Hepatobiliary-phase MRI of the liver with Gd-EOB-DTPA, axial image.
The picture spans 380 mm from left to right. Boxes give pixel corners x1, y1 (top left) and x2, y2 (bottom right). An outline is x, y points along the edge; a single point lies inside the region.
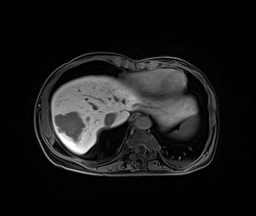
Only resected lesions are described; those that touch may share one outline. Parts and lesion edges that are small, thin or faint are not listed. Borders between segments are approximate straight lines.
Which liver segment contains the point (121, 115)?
Segment I (caudate lobe).
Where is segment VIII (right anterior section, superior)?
Outline 89,76 95,76 98,79 120,109 104,114 61,86 73,80.
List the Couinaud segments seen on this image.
Segments I, II, IV, VII and VIII.
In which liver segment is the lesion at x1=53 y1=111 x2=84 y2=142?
Segment VII.
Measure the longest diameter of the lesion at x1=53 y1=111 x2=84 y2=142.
About 55 mm.
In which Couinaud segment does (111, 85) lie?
Segment IV (left medial section).